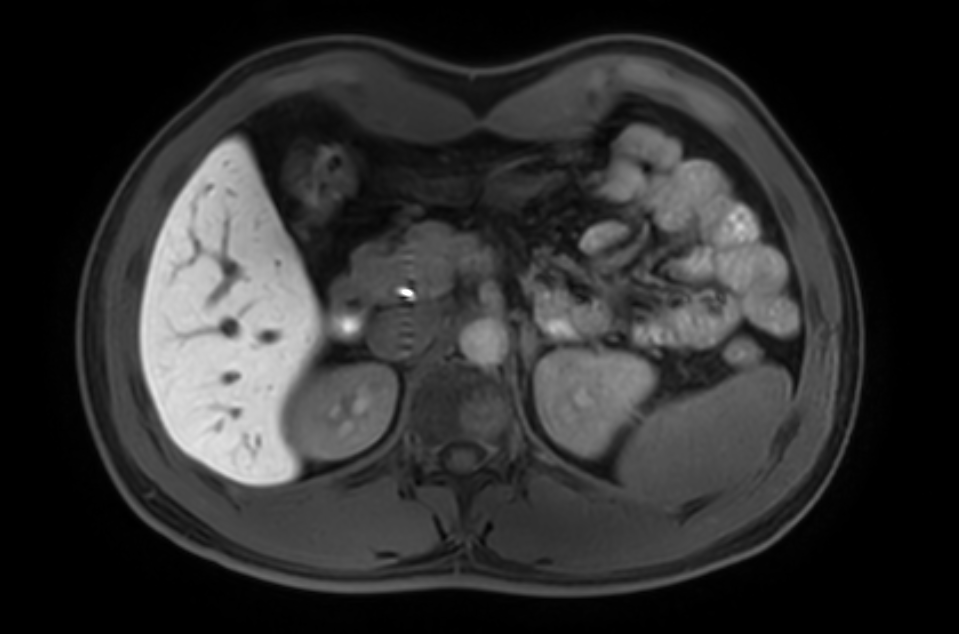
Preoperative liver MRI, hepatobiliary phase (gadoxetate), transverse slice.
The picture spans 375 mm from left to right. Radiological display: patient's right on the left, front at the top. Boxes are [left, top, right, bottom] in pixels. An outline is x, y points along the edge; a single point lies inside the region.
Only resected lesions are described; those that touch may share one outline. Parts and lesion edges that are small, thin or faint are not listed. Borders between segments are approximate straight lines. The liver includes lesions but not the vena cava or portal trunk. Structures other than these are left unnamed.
The liver occupies [139, 141, 319, 485]. The spleen occupies [617, 367, 787, 497]. The right paraspinal muscle group (erector spinae) lies at [240, 482, 454, 561]. The left paraspinal muscle group (erector spinae) is seen at [473, 479, 682, 565].
No lesion that was later resected is cut by this slice.